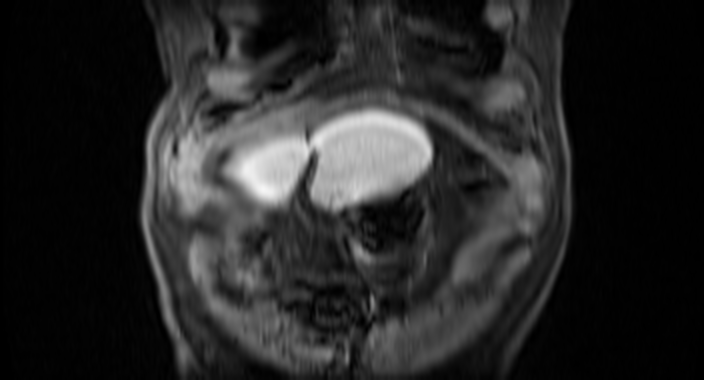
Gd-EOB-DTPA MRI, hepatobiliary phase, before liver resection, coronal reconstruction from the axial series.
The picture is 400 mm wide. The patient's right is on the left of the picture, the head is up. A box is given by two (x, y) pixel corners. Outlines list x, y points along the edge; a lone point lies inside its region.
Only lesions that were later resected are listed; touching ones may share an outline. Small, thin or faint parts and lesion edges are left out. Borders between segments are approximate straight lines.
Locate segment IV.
Outline (357, 111) (388, 111) (389, 120) (335, 141) (317, 141) (307, 149) (282, 200) (259, 200) (236, 178) (234, 164) (247, 148) (273, 137) (304, 137) (308, 143) (329, 121).
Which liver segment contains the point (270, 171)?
Segment IV.
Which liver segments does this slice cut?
Segments II, III and IV.
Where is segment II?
Outline (390, 116) (406, 116) (408, 121) (414, 121) (425, 133) (425, 141) (336, 141) (337, 137) (348, 137) (351, 132) (360, 132) (363, 127) (374, 127) (377, 121) (389, 121).
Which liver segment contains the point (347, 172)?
Segment III.